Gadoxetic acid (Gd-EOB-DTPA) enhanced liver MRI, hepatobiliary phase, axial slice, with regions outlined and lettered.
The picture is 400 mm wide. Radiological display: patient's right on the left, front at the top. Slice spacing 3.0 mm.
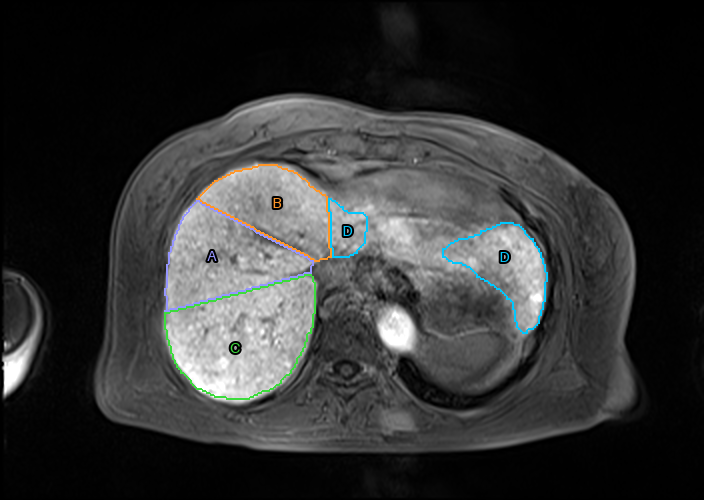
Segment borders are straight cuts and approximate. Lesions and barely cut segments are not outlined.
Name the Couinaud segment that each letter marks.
A: segment VIII
B: segment IV
C: segment VII
D: segment II